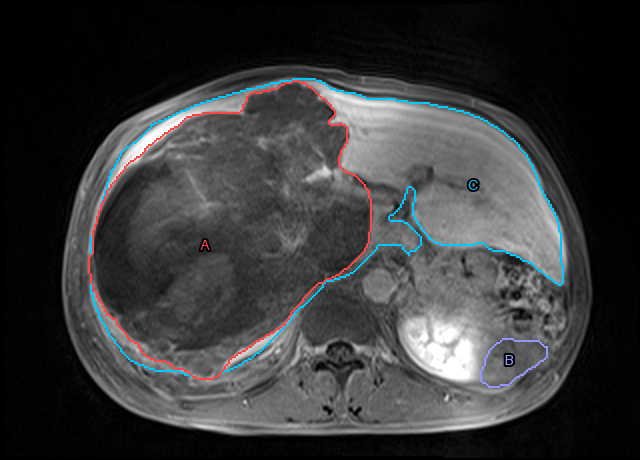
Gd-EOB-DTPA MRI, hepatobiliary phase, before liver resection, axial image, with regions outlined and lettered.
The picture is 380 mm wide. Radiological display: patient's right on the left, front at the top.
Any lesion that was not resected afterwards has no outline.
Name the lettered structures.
A: focal liver lesion (later resected)
B: spleen
C: liver